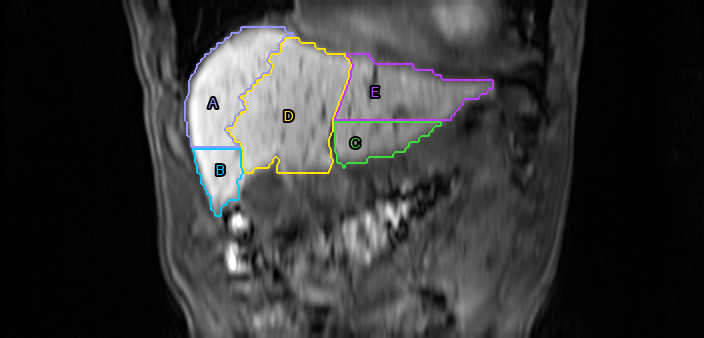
Hepatobiliary-phase MRI of the liver with Gd-EOB-DTPA, coronal reconstruction from the axial series, with lettered outlines.
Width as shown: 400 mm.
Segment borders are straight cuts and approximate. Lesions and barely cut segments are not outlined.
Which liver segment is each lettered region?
A: segment VIII
B: segment V
C: segment III
D: segment IV
E: segment II